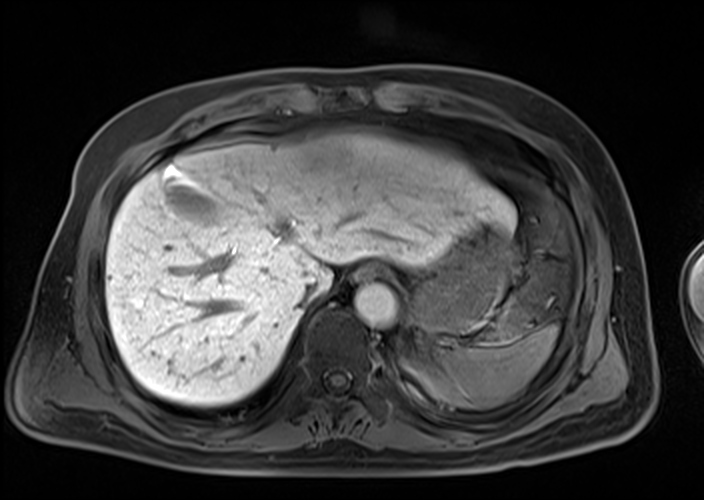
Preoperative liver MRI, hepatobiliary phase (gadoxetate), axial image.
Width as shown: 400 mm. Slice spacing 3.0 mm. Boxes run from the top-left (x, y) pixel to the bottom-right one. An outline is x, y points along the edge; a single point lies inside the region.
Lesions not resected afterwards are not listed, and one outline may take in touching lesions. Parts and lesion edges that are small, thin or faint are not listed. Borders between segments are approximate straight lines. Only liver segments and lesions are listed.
Segment I (caudate lobe) occupies outline 306,258 311,258 322,266 331,268 333,272 333,281 329,289 325,293 320,293 317,297 314,289 316,286 304,285 298,275 298,266 301,266. Segment II (left lateral section, superior) is seen at outline 344,132 385,136 457,158 507,196 517,210 517,227 476,225 421,269 387,257 343,265 318,259 274,148. Segment IV (left medial section) lies at outline 242,144 273,146 289,197 301,210 315,248 297,269 227,223 216,221 218,208 203,193 189,187 166,191 142,179 180,156. Segment VII (right posterior section, superior): outline 284,306 297,306 299,319 275,371 243,399 223,405 204,407 146,389 124,367 110,329 110,320. Segment VIII (right anterior section, superior): outline 138,180 165,190 169,203 192,222 200,226 223,222 234,232 279,256 282,262 287,260 305,286 299,303 108,321 104,309 104,272 110,230 124,196.